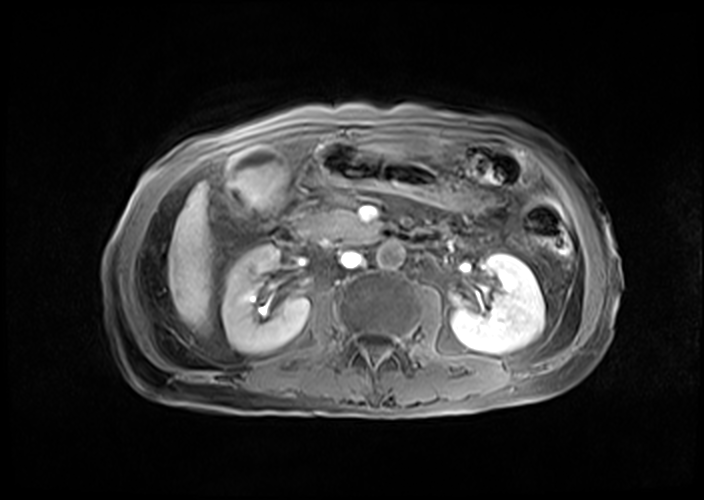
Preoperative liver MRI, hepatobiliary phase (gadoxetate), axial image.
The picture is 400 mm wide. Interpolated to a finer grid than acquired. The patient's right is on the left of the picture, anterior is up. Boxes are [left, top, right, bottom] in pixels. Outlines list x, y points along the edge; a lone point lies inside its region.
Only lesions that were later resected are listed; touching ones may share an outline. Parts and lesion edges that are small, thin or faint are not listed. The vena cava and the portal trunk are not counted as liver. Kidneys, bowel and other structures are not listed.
Liver: outline 200,182 207,182 207,231 211,238 209,325 205,331 194,329 180,317 168,285 174,224 188,194. Right paraspinal muscle group (erector spinae): (315, 379). The left paraspinal muscle group (erector spinae) lies at (433, 383).